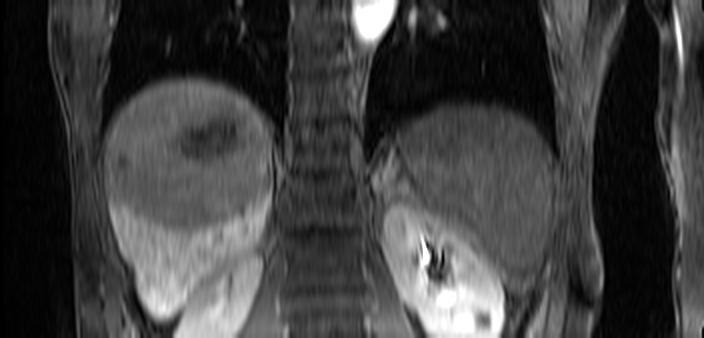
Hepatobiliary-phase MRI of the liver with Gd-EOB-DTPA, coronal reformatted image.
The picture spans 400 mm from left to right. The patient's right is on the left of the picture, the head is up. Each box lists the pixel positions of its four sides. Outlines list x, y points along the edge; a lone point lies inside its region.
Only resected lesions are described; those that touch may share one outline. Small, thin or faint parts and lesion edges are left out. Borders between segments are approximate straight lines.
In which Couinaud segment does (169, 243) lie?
Couinaud segment VI.
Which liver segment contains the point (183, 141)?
Couinaud segment VII.
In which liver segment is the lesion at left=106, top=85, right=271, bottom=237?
Couinaud segment VII with extension into Couinaud segment VI.
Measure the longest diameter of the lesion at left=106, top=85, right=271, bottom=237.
About 103 mm.
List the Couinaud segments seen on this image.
Couinaud segments VI and VII.